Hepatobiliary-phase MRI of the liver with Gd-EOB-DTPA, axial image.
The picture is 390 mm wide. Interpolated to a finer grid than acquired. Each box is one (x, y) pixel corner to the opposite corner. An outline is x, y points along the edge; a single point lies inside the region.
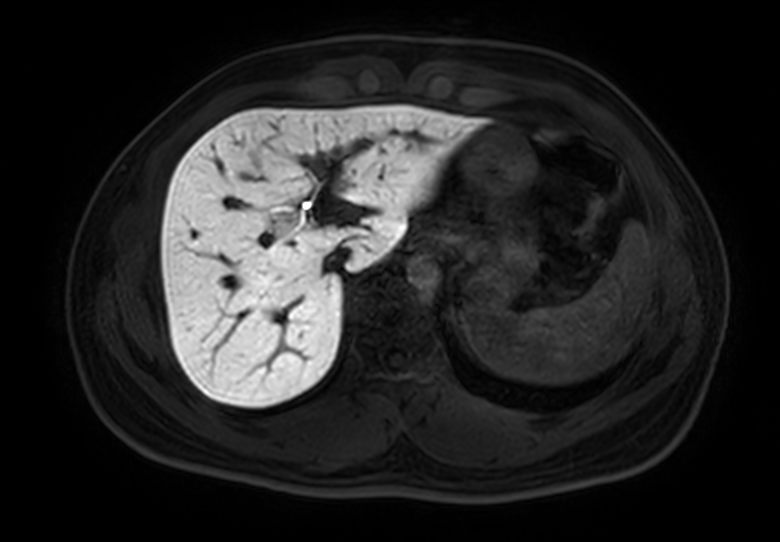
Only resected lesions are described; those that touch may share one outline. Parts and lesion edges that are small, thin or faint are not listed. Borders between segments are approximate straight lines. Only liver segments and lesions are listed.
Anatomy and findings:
- Segment 1: (322, 214) to (407, 271)
- Segment 3: (314, 108) to (491, 215)
- Segment 4: outline 256,108 313,108 317,112 323,155 301,164 313,180 311,193 301,203 292,201 202,139 202,134 222,118
- Segment 7: (162, 262) to (341, 405)
- Segment 8: outline 196,138 205,140 295,202 291,211 304,228 321,238 321,251 327,257 323,261 162,289 160,226 168,180 184,150